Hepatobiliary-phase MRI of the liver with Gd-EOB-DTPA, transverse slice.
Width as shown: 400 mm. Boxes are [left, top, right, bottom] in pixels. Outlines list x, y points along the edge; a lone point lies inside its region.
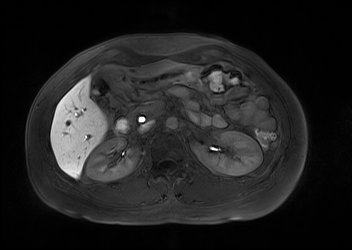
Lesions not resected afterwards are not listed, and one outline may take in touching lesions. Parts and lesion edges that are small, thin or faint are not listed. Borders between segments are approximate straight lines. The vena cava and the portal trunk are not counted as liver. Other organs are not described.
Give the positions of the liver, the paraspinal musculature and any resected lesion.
The liver is seen at [50, 74, 106, 177]. The right paraspinal musculature lies at (139, 191). The left paraspinal musculature lies at (196, 188).
No lesion that was later resected is cut by this slice.